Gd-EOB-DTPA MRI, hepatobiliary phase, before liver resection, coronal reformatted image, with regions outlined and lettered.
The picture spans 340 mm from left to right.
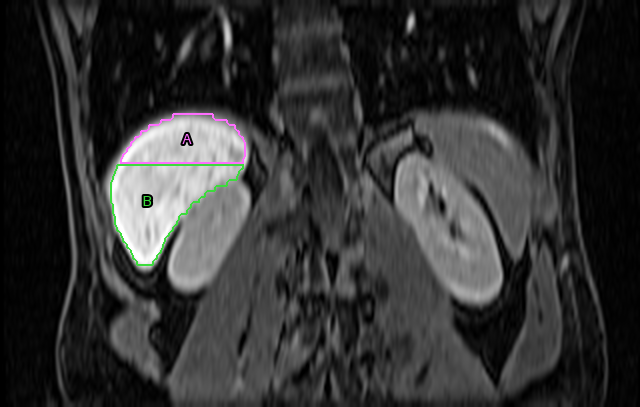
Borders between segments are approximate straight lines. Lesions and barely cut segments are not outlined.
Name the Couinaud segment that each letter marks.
A: S7
B: S6